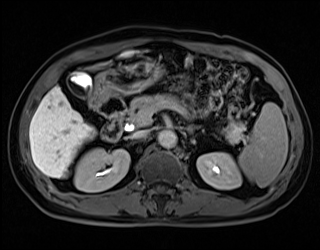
Hepatobiliary-phase MRI of the liver with Gd-EOB-DTPA, axial image.
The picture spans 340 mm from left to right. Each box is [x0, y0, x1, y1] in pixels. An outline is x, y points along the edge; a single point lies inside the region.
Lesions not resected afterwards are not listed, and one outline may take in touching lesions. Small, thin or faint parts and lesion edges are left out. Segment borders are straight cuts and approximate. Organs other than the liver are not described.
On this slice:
- Segment 5: [30, 87, 93, 134]
- Segment 6: [30, 133, 89, 177]